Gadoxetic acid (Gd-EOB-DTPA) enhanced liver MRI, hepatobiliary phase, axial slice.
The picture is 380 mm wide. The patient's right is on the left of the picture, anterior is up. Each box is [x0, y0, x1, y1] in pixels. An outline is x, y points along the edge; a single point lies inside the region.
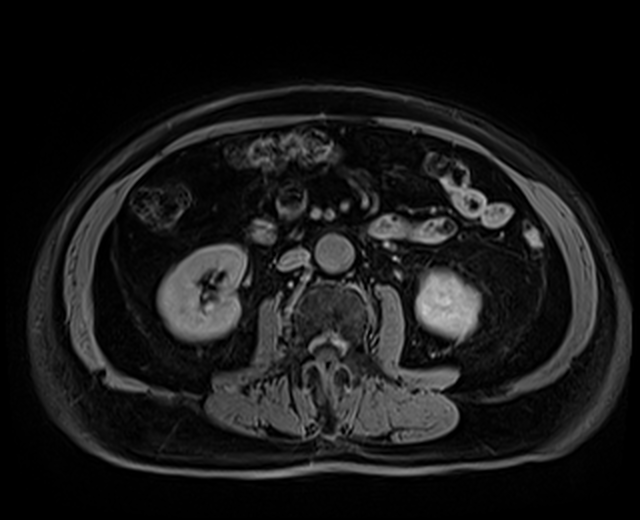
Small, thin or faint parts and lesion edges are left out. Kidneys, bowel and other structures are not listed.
Findings:
- Right paraspinal musculature: [204, 376, 315, 437]
- Left paraspinal musculature: [334, 384, 457, 445]